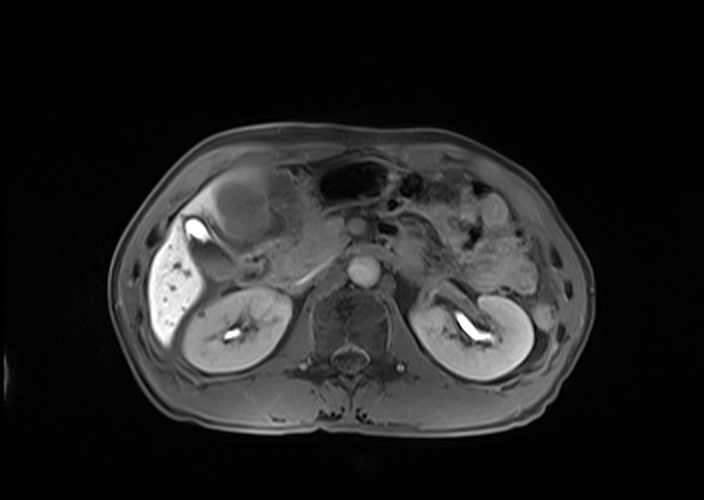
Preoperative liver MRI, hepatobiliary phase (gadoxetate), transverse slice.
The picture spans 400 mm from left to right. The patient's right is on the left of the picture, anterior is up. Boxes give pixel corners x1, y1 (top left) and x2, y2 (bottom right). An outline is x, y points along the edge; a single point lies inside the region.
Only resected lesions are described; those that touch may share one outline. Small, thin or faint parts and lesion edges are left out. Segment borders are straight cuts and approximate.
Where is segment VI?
Outline 150,272 203,276 205,280 201,295 183,314 169,345 162,345 152,329 148,299.
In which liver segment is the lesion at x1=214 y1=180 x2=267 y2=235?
Segment IV.
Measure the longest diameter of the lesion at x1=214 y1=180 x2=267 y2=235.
About 36 mm.
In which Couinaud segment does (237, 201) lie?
Segment IV.
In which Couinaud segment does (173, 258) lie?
Segment V.
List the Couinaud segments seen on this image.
Segments IV, V and VI.